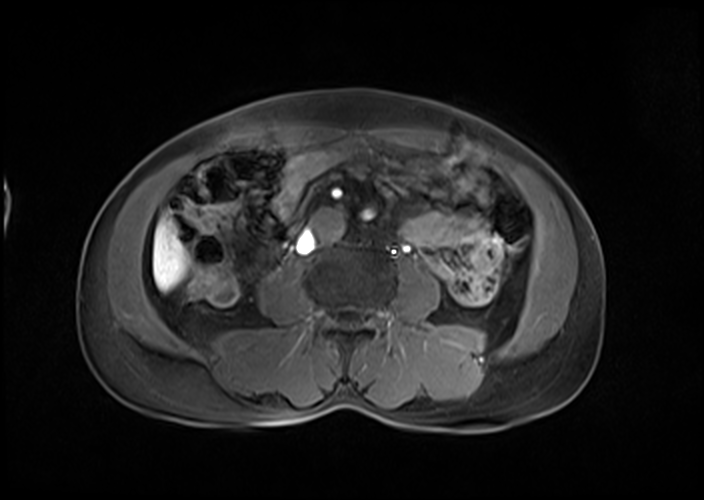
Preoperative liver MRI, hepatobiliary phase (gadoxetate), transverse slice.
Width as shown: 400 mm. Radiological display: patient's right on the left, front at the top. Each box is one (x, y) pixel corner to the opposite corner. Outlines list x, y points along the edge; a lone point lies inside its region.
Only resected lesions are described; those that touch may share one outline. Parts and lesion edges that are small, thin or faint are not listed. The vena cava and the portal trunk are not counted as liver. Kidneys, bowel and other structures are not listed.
Anatomy and findings:
- Liver: outline 160,218 169,218 173,222 187,254 187,273 169,291 162,291 154,277 154,236
No resected lesion lies on this slice.